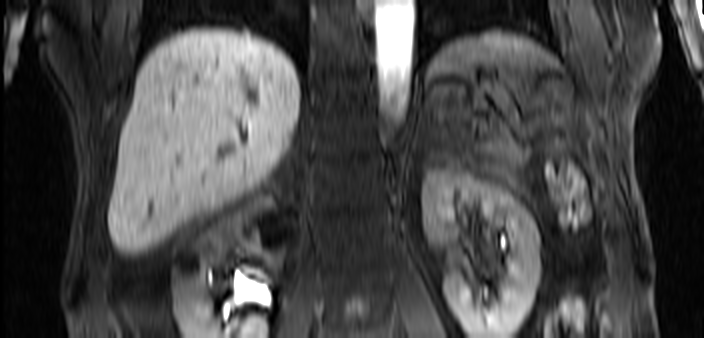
Preoperative liver MRI, hepatobiliary phase (gadoxetate), coronal reformat.
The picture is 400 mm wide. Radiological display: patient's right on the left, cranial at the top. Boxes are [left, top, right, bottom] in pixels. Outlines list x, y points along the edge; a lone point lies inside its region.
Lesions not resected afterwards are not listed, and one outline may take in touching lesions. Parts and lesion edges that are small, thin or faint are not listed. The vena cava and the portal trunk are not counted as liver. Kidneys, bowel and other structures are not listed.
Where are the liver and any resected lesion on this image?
Liver: outline 179,32 248,32 251,37 260,37 263,42 270,42 273,48 279,48 293,64 299,85 297,120 293,122 289,141 277,162 252,189 243,189 234,200 181,221 160,242 145,247 143,252 120,252 108,220 120,138 132,109 142,64 154,48. The liver lesion is seen at outline 241,79 248,79 249,80 249,83 251,85 251,88 253,91 252,94 250,93 250,91 248,89 241,89 240,88 240,80, longest diameter 10 mm here, hypointense relative to the liver.